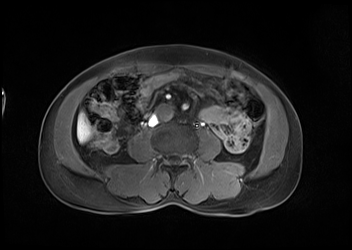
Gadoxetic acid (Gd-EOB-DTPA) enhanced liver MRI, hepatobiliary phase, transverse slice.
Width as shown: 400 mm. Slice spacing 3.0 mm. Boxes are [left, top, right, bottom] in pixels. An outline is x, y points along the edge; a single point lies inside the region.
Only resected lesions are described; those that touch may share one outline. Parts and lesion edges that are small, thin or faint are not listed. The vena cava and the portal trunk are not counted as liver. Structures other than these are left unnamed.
The liver lies at [77, 112, 89, 143].
No lesion that was later resected is cut by this slice.